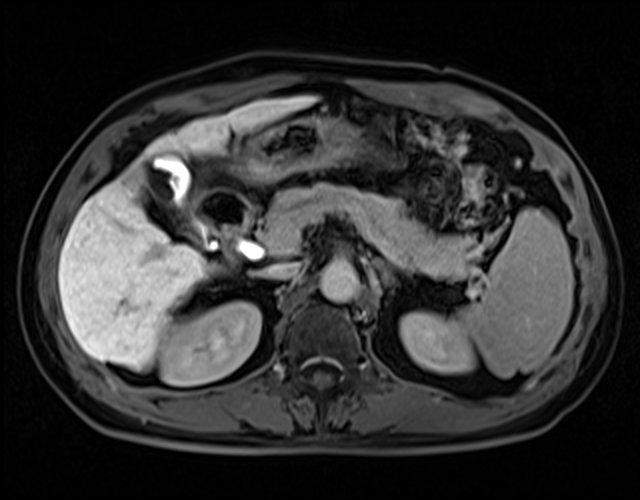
Hepatobiliary-phase MRI of the liver with Gd-EOB-DTPA, axial image.
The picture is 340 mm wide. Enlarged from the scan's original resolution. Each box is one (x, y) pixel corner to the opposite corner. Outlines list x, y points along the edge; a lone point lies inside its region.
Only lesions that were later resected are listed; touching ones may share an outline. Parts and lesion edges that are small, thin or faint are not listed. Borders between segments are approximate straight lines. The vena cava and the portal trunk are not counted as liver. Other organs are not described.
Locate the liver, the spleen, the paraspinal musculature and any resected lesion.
The liver is seen at box (60, 172) to (203, 369) and outline 292,96 315,96 315,101 307,107 284,113 249,129 234,129 230,125 223,145 215,151 184,153 177,149 150,149 156,140 181,130 190,122 227,116 232,110 256,100. Spleen: (460, 212) to (569, 375). The right paraspinal musculature lies at (160, 386) to (315, 435). The left paraspinal musculature occupies (328, 392) to (485, 435).
No resected lesion lies on this slice.